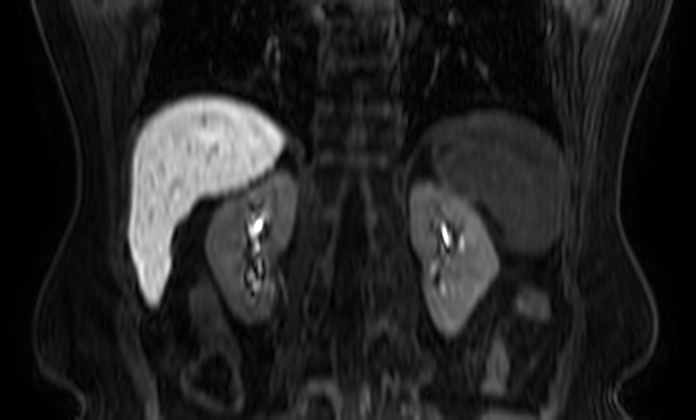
Liver MRI in the hepatobiliary phase after gadoxetic acid, coronal reconstruction from the axial series.
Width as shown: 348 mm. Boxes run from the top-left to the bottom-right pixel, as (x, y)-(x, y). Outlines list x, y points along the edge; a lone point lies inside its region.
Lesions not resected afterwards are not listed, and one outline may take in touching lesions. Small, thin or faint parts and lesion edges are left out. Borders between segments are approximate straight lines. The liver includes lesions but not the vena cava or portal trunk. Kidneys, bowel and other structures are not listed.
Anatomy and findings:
- Liver: outline (189, 96) (224, 96) (254, 108) (281, 133) (281, 146) (271, 166) (260, 175) (228, 191) (201, 195) (177, 221) (171, 233) (165, 282) (157, 298) (149, 299) (140, 282) (128, 234) (134, 153) (148, 121) (169, 104)
- Spleen: (434, 124)-(557, 251)
This slice passes through no resected lesion.